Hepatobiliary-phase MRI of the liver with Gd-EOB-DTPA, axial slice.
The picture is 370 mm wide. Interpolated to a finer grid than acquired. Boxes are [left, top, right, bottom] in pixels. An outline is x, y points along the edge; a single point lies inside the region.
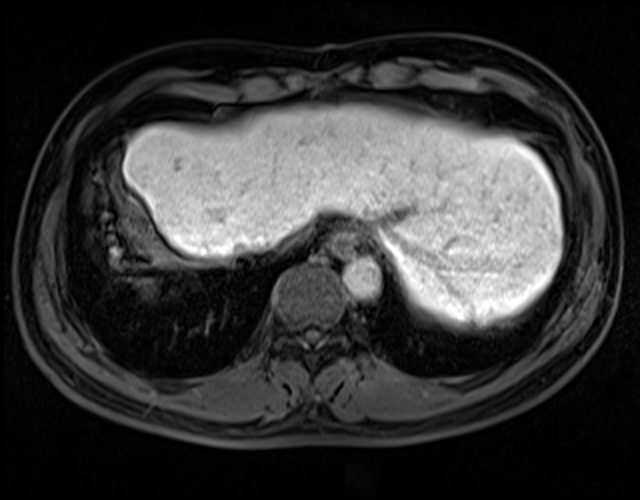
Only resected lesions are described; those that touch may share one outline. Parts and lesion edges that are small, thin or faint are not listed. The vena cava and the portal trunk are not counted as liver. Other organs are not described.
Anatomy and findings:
- Liver: [124, 106, 557, 321]